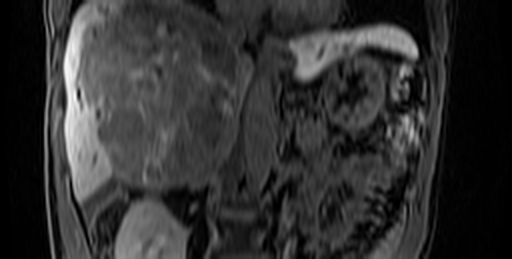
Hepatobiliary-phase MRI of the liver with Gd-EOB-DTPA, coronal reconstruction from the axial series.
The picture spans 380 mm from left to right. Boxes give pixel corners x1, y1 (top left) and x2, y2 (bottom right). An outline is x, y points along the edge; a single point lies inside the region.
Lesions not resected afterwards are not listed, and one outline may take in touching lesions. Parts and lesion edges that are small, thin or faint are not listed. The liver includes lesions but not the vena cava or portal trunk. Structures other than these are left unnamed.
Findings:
- Liver: box x1=64 y1=0 x2=253 y2=201 and outline 359,24 398,24 404,32 415,37 419,59 407,60 405,56 400,55 397,48 354,48 352,52 328,52 327,55 331,59 326,64 319,65 320,72 296,71 302,65 298,53 293,52 292,45 288,43 293,36 313,36 315,32 349,32
- Liver lesion: x1=80 y1=0 x2=239 y2=193; measuring 147 mm on this slice; hypointense to the surrounding liver